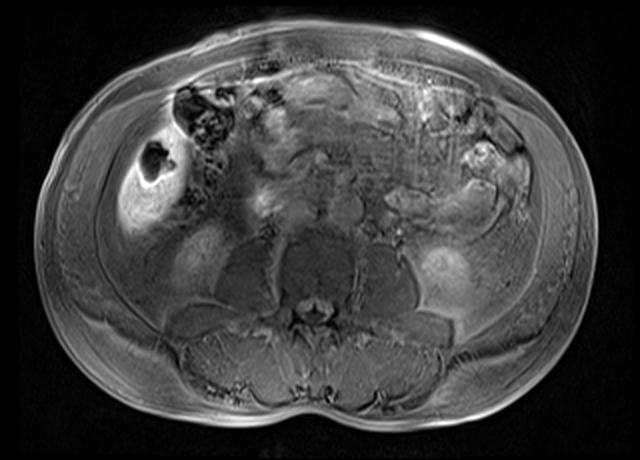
Hepatobiliary-phase MRI of the liver with Gd-EOB-DTPA, transverse slice.
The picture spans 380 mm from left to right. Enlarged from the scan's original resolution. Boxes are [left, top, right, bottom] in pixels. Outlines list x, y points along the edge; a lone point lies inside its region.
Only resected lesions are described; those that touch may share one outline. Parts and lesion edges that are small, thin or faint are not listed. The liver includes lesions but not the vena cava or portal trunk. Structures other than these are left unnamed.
{"liver": "outline 172,124 185,136 179,189 159,217 139,229 126,229 118,211 122,184 140,148", "right paraspinal muscle group": "outline 210,334 255,340 272,350 280,342 299,340 303,346 303,371 299,383 291,388 291,397 279,403 262,403 250,393 249,387 243,393 222,393 211,383 190,373 184,363 186,350", "left paraspinal muscle group": "outline 370,344 425,348 437,360 439,373 423,391 405,403 402,403 403,399 390,399 378,391 369,405 338,405 336,392 328,383 326,354 340,346 363,350"}
No lesion that was later resected is cut by this slice.